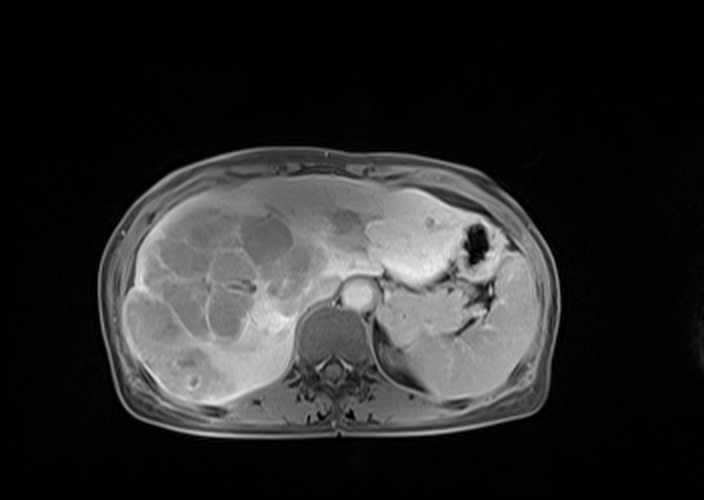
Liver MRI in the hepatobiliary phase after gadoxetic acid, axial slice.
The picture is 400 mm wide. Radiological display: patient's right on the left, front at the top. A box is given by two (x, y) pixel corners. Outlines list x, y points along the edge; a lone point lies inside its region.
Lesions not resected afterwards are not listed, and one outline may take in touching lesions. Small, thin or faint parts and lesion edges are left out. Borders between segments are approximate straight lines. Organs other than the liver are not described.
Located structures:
- S1: outline (350, 252) (365, 252) (375, 256) (383, 264) (385, 271) (379, 275) (356, 273) (345, 279) (330, 277) (330, 270) (338, 259) (338, 254)
- S2: (360, 184)-(475, 287)
- S4: outline (316, 176) (337, 176) (373, 184) (359, 251) (336, 251)
- S7: outline (136, 258) (299, 312) (287, 371) (269, 385) (244, 393) (225, 405) (182, 407) (164, 397) (150, 372) (130, 353) (122, 335) (122, 304) (134, 285)
- S8: outline (300, 176) (315, 176) (337, 259) (329, 270) (329, 277) (301, 300) (299, 311) (136, 257) (150, 230) (174, 206) (190, 196) (206, 190) (241, 188) (254, 180)
- Hepatic lesion: (124, 198)-(329, 405); located in S7 and S8; longest diameter 123 mm here